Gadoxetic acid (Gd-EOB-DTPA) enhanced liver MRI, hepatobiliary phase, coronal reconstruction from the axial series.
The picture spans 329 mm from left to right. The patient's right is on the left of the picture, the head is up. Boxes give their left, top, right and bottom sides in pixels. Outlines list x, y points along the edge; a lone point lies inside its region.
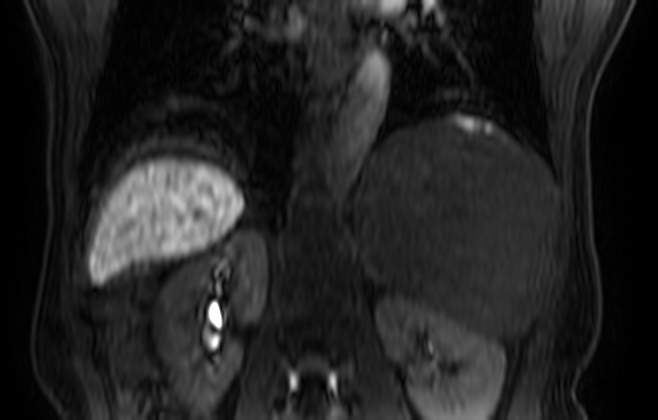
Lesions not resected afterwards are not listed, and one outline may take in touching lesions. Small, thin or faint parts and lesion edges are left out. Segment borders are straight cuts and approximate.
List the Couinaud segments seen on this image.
Segments II, VI and VII.
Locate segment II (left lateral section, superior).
left=452, top=116, right=495, bottom=131.
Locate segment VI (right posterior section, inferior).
left=90, top=184, right=245, bottom=287.
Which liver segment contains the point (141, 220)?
Segment VI (right posterior section, inferior).